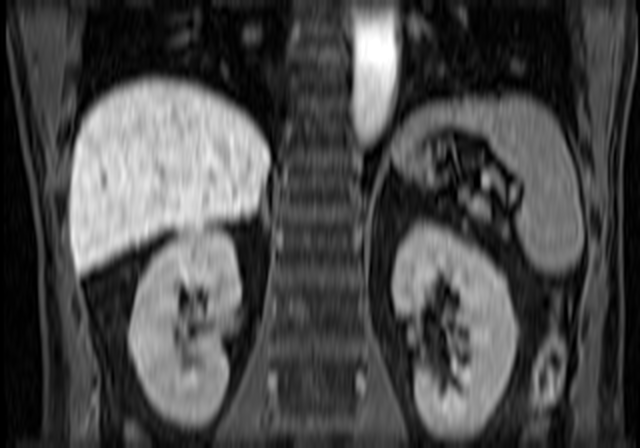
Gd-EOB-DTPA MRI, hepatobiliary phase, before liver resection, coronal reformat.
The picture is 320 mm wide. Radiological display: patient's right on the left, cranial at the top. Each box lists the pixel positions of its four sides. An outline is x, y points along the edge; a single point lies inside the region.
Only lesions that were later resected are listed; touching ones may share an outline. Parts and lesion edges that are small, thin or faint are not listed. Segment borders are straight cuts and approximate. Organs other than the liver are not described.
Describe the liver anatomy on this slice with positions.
Segment 6: (103, 223). Segment 7 is seen at (154, 134).
No resected lesion lies on this slice.